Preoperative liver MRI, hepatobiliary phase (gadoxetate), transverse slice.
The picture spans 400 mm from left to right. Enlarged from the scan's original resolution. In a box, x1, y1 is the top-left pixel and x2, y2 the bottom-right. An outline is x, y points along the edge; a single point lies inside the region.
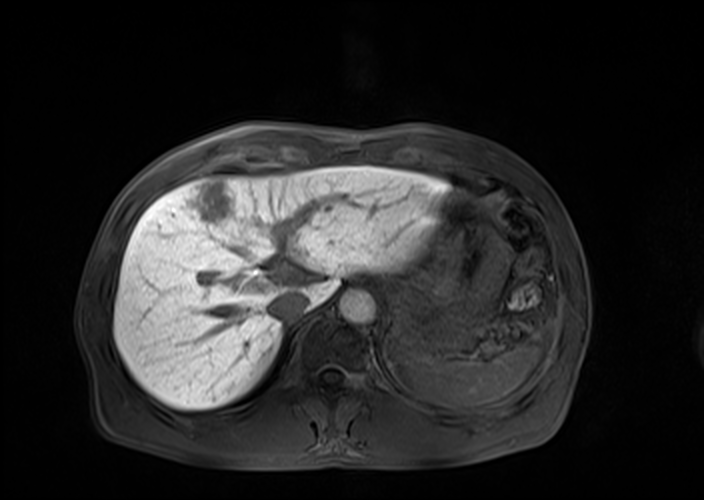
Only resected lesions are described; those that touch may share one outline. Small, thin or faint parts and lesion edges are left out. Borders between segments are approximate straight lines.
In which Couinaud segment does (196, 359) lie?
Segment VII.
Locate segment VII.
x1=114 y1=306 x2=279 y2=409.
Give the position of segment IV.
Outline 240,176 287,176 289,217 273,224 271,241 275,249 263,259 186,185.
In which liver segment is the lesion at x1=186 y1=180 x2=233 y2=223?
Segment IV, extending into segment VIII.
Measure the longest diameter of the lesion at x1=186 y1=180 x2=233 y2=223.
About 28 mm.
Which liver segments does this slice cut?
Segments I, II, IV, VII and VIII.
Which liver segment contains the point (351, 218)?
Segment II.